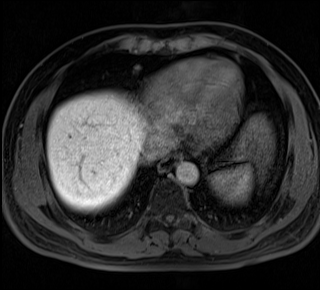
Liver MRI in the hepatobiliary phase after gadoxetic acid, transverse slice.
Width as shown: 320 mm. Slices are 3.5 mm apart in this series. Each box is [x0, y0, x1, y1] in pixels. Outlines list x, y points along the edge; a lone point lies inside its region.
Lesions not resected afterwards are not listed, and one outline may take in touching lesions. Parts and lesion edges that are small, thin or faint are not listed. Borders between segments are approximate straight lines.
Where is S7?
Outline 131,166 134,166 134,169 127,183 117,195 101,205 94,207 74,206 67,202 56,188.
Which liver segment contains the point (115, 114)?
S4.
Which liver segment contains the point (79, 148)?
S8.
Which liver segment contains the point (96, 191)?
S7.
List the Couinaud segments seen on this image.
S4, S7 and S8.